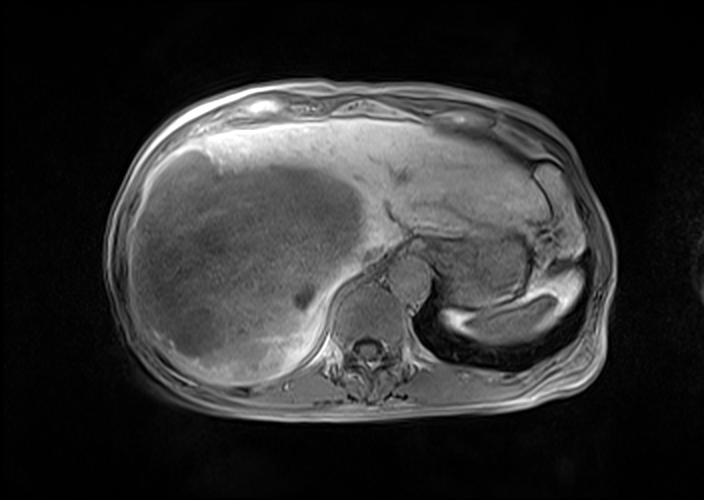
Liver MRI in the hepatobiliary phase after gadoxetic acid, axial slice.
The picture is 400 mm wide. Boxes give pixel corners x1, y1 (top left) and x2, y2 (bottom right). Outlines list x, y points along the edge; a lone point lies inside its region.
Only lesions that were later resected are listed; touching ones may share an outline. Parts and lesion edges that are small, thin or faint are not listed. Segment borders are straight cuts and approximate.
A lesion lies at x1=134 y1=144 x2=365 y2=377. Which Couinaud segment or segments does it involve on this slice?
Segments VII and VIII.
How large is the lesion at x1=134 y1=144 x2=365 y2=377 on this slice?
About 141 mm.
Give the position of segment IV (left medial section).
Outline 330,118 383,120 385,215 373,222 363,241 242,129 272,122.
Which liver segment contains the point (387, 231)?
Segment I (caudate lobe).
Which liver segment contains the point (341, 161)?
Segment IV (left medial section).
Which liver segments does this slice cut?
Segments I, II, IV, VII and VIII.